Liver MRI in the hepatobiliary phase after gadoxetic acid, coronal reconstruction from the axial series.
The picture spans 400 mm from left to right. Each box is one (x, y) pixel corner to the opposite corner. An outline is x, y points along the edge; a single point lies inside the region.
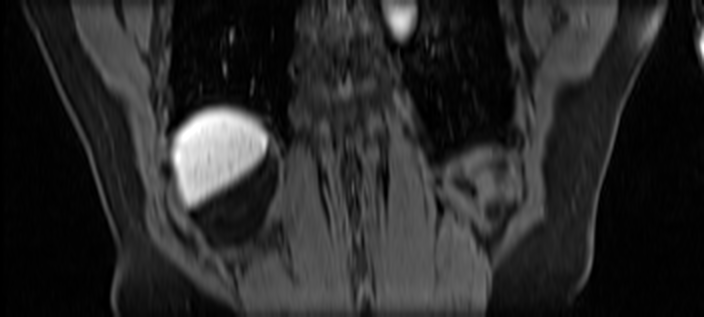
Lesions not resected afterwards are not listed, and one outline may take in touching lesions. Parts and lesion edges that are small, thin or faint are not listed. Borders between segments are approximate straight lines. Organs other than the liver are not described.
Couinaud segment VI occupies (174, 126) to (265, 205). Couinaud segment VII occupies (188, 111) to (257, 126).
This slice passes through no resected lesion.